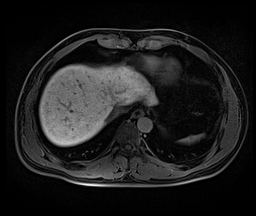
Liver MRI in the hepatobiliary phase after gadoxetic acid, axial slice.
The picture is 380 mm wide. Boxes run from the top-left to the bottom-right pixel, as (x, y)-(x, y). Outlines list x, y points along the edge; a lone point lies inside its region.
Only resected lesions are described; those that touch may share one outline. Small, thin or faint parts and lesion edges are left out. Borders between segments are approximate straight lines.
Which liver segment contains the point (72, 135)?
Segment VII.
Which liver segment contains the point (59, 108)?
Segment VIII.
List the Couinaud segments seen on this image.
Segments II, IV, VII and VIII.
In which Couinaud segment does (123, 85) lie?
Segment II.